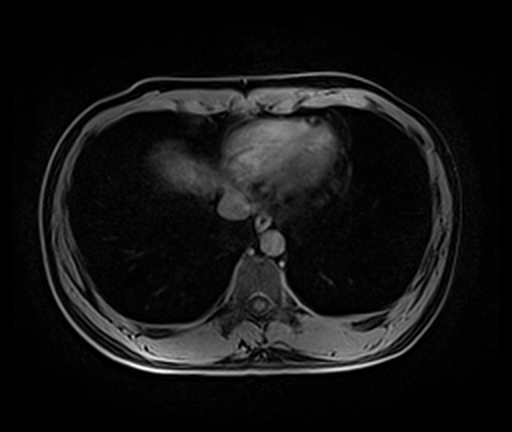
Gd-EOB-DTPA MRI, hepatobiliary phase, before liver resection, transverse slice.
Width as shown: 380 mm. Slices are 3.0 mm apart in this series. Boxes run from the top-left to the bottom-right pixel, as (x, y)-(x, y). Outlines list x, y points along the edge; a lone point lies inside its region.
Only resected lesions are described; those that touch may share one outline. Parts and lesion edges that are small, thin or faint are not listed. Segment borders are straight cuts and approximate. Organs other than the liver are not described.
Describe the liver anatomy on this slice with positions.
Couinaud segment IV is seen at (184, 165). Couinaud segment VIII: (176, 174).